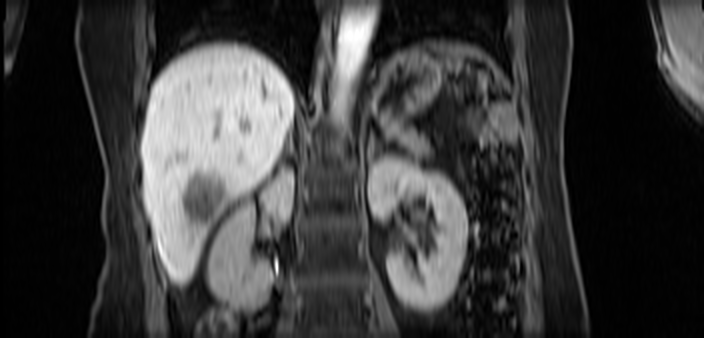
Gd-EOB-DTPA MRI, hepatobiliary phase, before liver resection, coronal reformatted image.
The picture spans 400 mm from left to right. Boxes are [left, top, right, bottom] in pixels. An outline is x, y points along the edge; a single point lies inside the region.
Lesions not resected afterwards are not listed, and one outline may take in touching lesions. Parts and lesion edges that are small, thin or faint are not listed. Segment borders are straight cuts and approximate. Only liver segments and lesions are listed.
{"segment 6": "outline 142,132 285,132 281,157 271,172 254,189 243,194 236,205 227,205 223,215 213,223 188,284 172,283 152,241 152,228 142,194", "segment 7": "outline 213,42 240,42 243,48 259,48 267,61 274,63 285,75 285,83 295,101 290,131 142,131 150,91 154,80 160,77 160,70 181,53 188,53 190,48 210,48"}